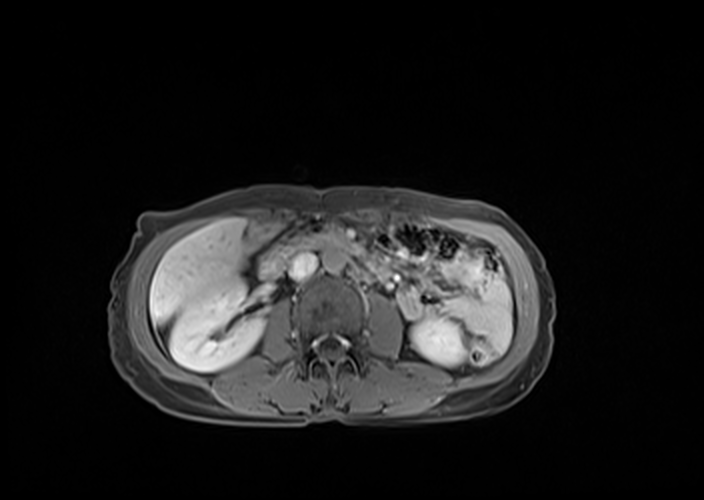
Liver MRI in the hepatobiliary phase after gadoxetic acid, axial slice.
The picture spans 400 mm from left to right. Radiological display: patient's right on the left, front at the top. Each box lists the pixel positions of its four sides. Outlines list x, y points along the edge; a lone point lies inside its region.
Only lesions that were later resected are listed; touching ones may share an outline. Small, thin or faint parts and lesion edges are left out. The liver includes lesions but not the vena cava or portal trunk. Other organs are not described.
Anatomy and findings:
- Liver: outline (228, 218) (243, 220) (239, 263) (213, 285) (184, 299) (163, 323) (154, 323) (150, 319) (150, 282) (168, 250) (190, 234)
- Right paraspinal muscle group: outline (284, 372) (289, 372) (298, 384) (304, 380) (319, 384) (319, 395) (301, 413) (292, 409) (276, 411) (273, 415) (242, 415) (218, 401) (208, 387) (220, 378) (239, 378) (248, 374) (271, 378)
- Left paraspinal muscle group: outline (366, 370) (386, 374) (427, 374) (437, 384) (437, 395) (405, 413) (390, 413) (381, 407) (348, 413) (343, 405) (336, 407) (336, 382) (340, 378) (353, 378) (359, 382)